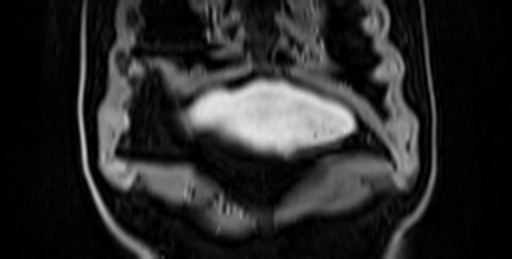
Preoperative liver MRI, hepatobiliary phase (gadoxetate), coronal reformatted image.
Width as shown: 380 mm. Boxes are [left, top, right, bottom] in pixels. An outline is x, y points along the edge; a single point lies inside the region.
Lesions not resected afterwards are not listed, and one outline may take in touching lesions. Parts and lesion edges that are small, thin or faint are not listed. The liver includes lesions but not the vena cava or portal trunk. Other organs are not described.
Liver: [168, 81, 357, 157].
This slice passes through no resected lesion.